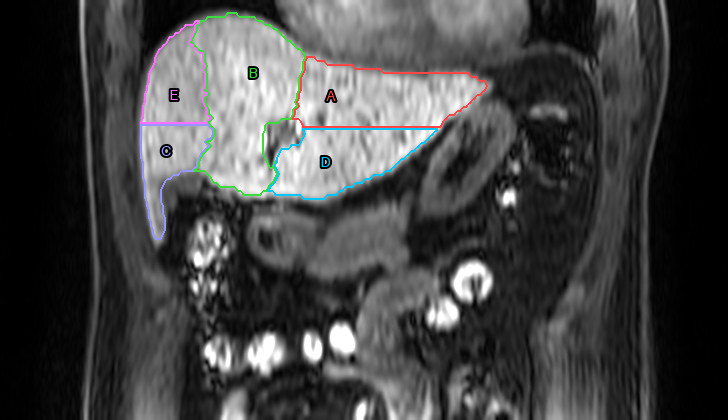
Liver MRI in the hepatobiliary phase after gadoxetic acid, coronal reconstruction from the axial series, with regions outlined and lettered.
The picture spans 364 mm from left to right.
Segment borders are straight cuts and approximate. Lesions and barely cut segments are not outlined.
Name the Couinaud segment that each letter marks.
A: Couinaud segment II
B: Couinaud segment IV
C: Couinaud segment V
D: Couinaud segment III
E: Couinaud segment VIII